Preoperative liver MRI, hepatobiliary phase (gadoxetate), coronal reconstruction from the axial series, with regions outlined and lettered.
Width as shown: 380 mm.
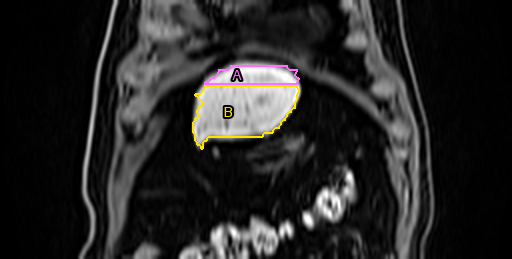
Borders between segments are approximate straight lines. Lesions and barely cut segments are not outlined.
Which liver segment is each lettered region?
A: segment II
B: segment III